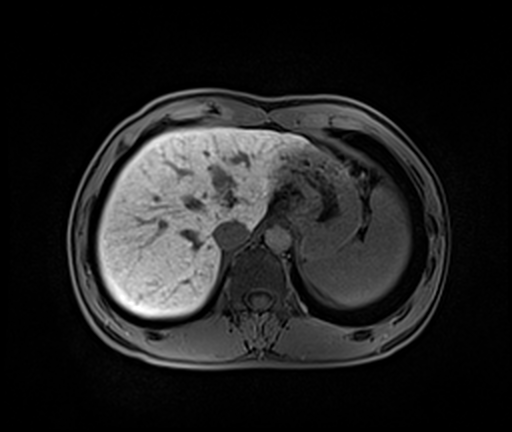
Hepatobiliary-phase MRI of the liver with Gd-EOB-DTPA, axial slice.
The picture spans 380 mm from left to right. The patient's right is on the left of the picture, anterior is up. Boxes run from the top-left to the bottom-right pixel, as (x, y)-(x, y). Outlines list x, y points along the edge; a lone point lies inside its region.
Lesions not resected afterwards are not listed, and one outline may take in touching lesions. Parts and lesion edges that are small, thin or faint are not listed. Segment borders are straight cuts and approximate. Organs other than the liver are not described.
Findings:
- Segment I (caudate lobe): outline (238, 200) (265, 202) (265, 213) (253, 229) (248, 229) (239, 221) (220, 221) (220, 210)
- Segment II (left lateral section, superior): outline (220, 128) (271, 130) (280, 134) (291, 134) (303, 140) (303, 145) (286, 149) (279, 156) (275, 181) (267, 196) (267, 203) (259, 199) (238, 199) (234, 195)
- Segment IV (left medial section): outline (182, 128) (221, 130) (227, 173) (218, 173) (215, 176) (215, 185) (225, 188) (225, 205) (219, 210) (219, 215) (210, 213) (188, 197) (138, 153) (156, 136)
- Segment VII (right posterior section, superior): outline (100, 234) (213, 236) (219, 248) (219, 265) (215, 281) (203, 303) (189, 313) (161, 317) (140, 315) (122, 305) (110, 293) (102, 277) (98, 255)
- Segment VIII (right anterior section, superior): outline (136, 154) (204, 210) (219, 216) (221, 223) (211, 235) (100, 233) (100, 220) (110, 192) (124, 166)
This slice passes through no resected lesion.